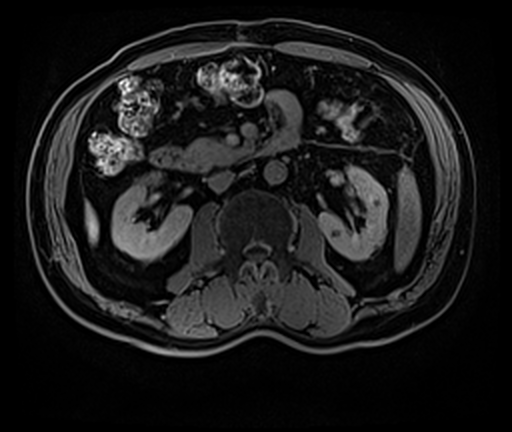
Gd-EOB-DTPA MRI, hepatobiliary phase, before liver resection, axial image.
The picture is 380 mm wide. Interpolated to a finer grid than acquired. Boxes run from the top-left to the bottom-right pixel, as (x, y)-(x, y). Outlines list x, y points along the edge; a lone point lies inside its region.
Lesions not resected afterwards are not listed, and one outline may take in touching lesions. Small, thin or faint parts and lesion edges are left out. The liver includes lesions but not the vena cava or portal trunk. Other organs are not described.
{"liver": "(86, 206)-(97, 241)", "spleen": "(394, 168)-(419, 267)"}
No resected lesion lies on this slice.